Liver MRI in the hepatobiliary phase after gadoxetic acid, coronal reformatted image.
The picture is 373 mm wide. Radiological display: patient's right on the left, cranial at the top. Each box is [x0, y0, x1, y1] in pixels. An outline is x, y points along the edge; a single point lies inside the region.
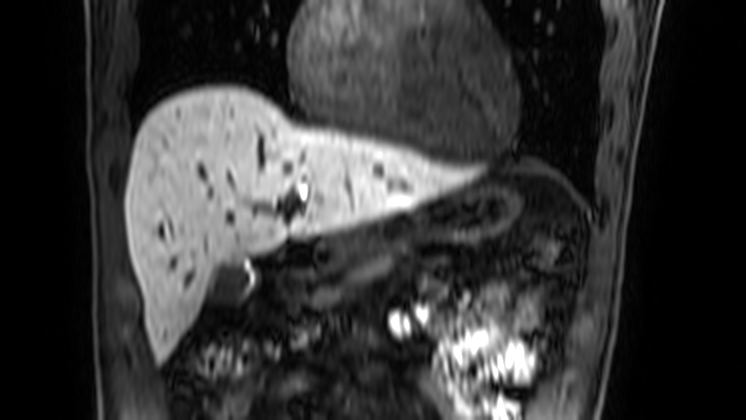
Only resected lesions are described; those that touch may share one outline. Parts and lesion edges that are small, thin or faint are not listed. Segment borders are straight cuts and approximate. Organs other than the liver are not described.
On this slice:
- Segment II: outline 310,128 319,132 348,132 365,140 400,140 407,148 420,152 425,160 442,160 461,168 465,164 482,164 483,174 464,187 308,187 304,169
- Segment III: outline 307,188 459,190 437,191 436,199 423,201 426,207 395,211 378,227 347,227 344,231 299,235 293,239 288,221 302,210 301,204 310,202
- Segment IV: outline 204,84 240,84 249,92 262,92 291,124 309,128 303,169 307,187 277,201 285,217 283,242 274,251 223,255 209,265 204,291 206,205 198,174
- Segment V: outline 126,212 205,212 201,310 179,337 179,346 169,351 156,367 158,361 152,358 156,353 146,346 150,337 136,286 140,281 132,274 128,258
- Segment VIII: outline 195,84 203,84 197,153 201,170 197,174 205,211 126,211 136,137 146,113 171,92 188,92